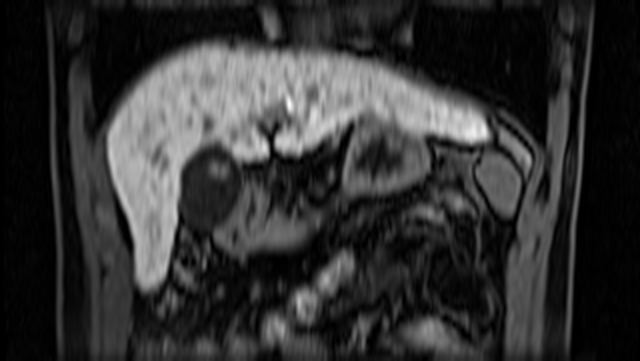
Hepatobiliary-phase MRI of the liver with Gd-EOB-DTPA, coronal reconstruction from the axial series.
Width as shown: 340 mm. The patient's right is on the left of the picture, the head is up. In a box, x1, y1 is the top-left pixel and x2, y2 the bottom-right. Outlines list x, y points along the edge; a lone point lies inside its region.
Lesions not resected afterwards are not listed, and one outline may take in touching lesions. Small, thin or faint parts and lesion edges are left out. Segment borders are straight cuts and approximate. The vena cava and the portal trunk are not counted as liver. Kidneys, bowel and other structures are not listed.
The liver occupies outline 213,39 249,51 328,51 378,62 470,107 485,133 480,140 413,134 363,112 314,146 279,151 276,136 292,114 277,106 257,125 264,157 233,157 205,140 185,159 167,269 154,287 141,287 108,136 145,73 165,56. The spleen occupies x1=478 y1=152 x2=515 y2=213.